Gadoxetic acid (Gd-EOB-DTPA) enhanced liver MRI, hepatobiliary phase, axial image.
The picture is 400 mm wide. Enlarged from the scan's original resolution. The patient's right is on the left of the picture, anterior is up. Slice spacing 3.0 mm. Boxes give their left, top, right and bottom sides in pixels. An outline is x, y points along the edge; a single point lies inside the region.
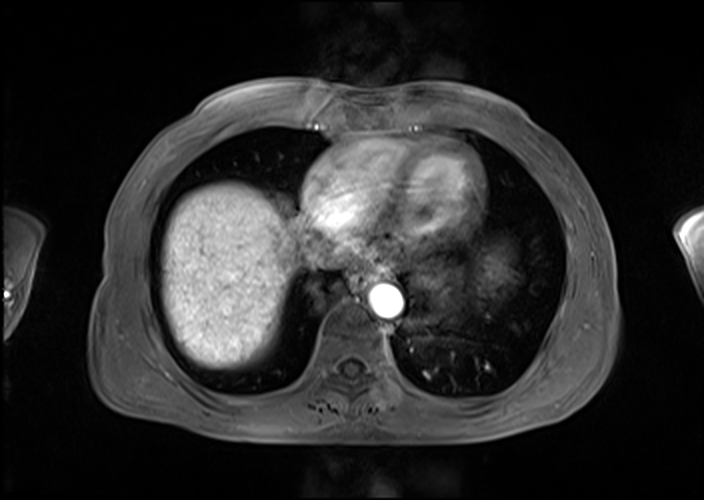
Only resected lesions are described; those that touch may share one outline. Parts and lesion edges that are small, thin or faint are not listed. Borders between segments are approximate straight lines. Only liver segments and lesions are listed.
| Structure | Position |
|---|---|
| segment IV (left medial section) | outline (216, 186) (243, 186) (253, 190) (271, 206) (279, 220) (279, 229) (264, 221) (261, 217) (254, 215) (251, 211) (244, 209) (241, 205) (234, 203) (231, 199) (224, 197) (221, 193) (214, 191) (212, 188) |
| segment VII (right posterior section, superior) | outline (284, 268) (285, 285) (277, 304) (275, 323) (271, 335) (259, 349) (245, 359) (223, 365) (204, 363) (188, 353) (176, 335) (170, 312) |
| segment VIII (right anterior section, superior) | outline (210, 188) (277, 228) (285, 248) (285, 267) (170, 311) (164, 285) (168, 230) (180, 204) |
No lesion that was later resected is cut by this slice.